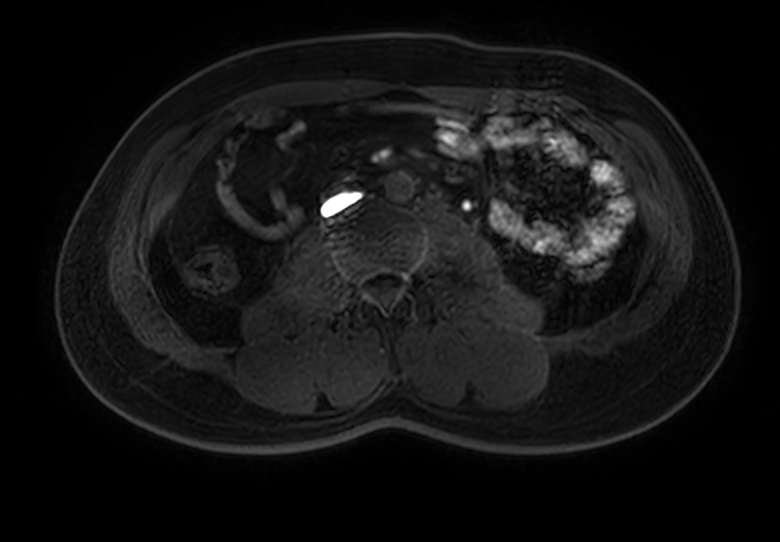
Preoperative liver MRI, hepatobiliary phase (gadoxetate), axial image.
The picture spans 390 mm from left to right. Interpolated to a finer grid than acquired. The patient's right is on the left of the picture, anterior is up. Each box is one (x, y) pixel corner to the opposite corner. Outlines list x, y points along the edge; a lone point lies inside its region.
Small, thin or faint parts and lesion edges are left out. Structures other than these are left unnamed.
The right back muscle group (paraspinal) lies at outline 314,326 331,326 350,336 375,328 377,339 383,340 385,373 369,395 347,407 332,407 323,395 318,395 313,411 280,411 244,389 238,375 240,348 262,334 281,334 295,340. The left back muscle group (paraspinal) lies at outline 460,312 511,324 541,340 547,377 533,397 517,407 488,407 475,387 468,387 455,403 438,403 418,389 402,361 404,336 422,326 431,334 440,320.